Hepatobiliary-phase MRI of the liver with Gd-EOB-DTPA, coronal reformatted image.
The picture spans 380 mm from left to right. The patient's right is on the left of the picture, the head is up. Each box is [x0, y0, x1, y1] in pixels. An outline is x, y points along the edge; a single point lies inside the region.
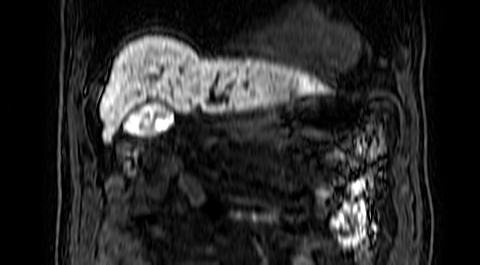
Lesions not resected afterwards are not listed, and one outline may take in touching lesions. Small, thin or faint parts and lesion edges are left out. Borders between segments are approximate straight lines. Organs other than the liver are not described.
Segment II is seen at outline 204,58 205,61 211,61 212,58 219,58 220,61 225,61 226,58 260,58 261,61 284,63 285,66 294,66 307,71 327,90 201,90. Segment III: outline 201,91 324,92 308,92 307,95 295,95 283,102 277,102 276,105 271,105 270,108 223,110 222,113 207,113 200,102 199,96. Segment IV: outline 148,35 178,40 188,45 198,58 203,58 199,102 187,113 180,113 168,102 151,100 150,97 140,102 135,100 138,91 132,87 136,67 133,65 134,50 137,40. Segment V: outline 104,96 137,96 134,98 137,101 135,105 124,114 117,128 108,138 104,138 103,135 105,124 100,113. Segment VIII lies at outline 131,43 135,43 132,63 135,67 131,87 137,91 137,95 105,95 114,63 122,50.
This slice passes through no resected lesion.